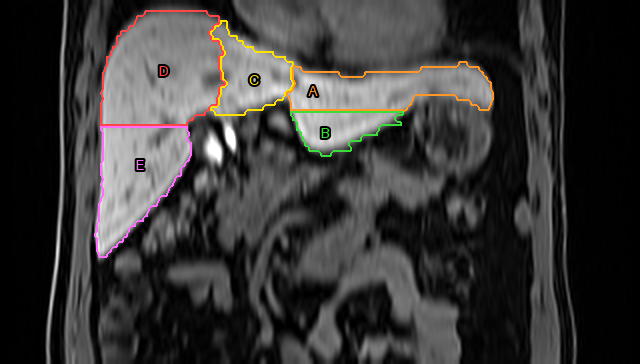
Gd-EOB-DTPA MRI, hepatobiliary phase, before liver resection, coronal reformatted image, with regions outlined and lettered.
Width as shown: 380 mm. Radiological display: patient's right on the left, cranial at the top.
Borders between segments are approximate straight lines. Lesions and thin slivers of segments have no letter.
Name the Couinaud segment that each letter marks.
A: S2
B: S3
C: S4
D: S8
E: S5